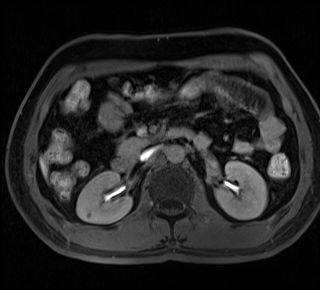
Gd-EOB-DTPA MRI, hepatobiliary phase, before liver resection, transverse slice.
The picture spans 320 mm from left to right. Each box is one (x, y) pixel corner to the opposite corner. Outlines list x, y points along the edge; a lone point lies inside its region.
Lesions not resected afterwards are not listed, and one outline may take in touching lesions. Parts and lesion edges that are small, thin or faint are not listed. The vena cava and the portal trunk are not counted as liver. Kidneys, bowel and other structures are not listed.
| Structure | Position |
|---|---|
| right paraspinal musculature | (75, 216) to (168, 252) |
| left paraspinal musculature | (174, 215) to (269, 249) |
No lesion that was later resected is cut by this slice.